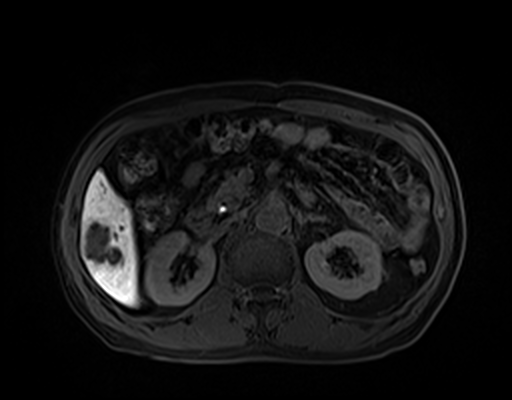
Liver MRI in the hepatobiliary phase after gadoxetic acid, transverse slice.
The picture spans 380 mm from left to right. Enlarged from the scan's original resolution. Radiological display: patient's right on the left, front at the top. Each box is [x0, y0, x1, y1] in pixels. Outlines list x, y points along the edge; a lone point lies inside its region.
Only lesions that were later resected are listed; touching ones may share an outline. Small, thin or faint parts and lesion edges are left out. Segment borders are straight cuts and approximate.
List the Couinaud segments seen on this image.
Segments V and VI.
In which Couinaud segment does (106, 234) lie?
Segment V.
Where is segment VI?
[86, 256, 137, 305].
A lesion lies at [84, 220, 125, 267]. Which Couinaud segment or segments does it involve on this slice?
Segment V.